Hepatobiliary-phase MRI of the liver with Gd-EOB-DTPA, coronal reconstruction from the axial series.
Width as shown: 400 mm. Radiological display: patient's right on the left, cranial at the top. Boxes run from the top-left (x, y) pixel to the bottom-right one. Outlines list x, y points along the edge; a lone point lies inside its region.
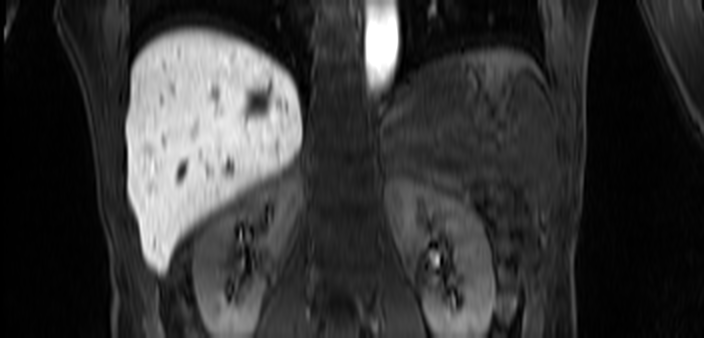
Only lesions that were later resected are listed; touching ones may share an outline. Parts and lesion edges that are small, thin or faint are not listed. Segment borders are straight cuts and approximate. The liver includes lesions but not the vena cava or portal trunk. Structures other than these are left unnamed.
The liver lies at outline 169,26 220,26 223,32 244,37 280,63 295,85 301,146 293,154 293,162 270,179 251,184 236,200 223,200 205,210 177,239 167,273 157,274 148,267 142,252 136,212 128,199 128,70 138,48. The spleen occupies outline 519,74 533,75 551,117 555,159 555,183 551,186 551,194 532,194 530,180 514,162 512,101 520,83.
This slice passes through no resected lesion.